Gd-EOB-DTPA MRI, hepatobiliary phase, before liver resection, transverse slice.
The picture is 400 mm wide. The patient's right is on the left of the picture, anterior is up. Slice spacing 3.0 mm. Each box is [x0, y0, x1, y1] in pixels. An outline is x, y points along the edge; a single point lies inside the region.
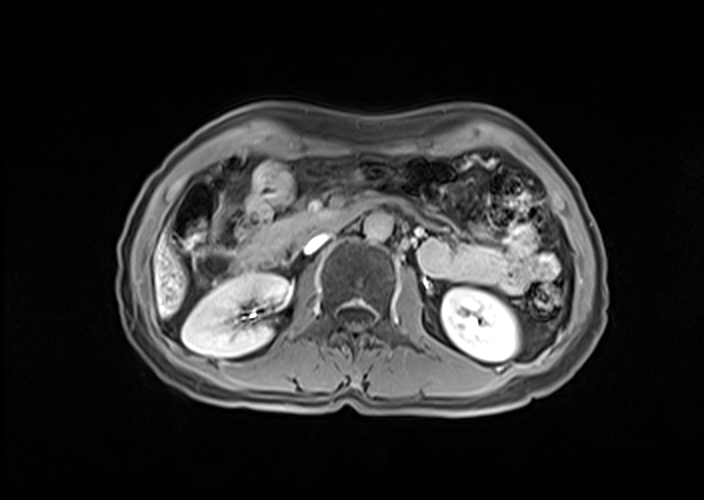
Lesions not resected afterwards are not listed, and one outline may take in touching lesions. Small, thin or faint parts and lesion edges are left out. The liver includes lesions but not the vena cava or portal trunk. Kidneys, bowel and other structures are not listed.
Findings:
- Liver: outline 160,236 165,236 179,258 185,278 185,299 177,304 169,317 160,317 154,283 154,256
- Right paraspinal muscle group (erector spinae): outline 304,344 313,344 318,350 335,350 345,356 347,373 337,391 302,391 295,383 293,389 248,387 247,383 226,379 222,373 224,366 277,360 288,350
- Left paraspinal muscle group (erector spinae): outline 398,350 428,360 483,366 493,372 493,379 487,387 469,393 428,395 424,391 419,395 372,395 368,378 360,373 360,356 368,352
This slice passes through no resected lesion.